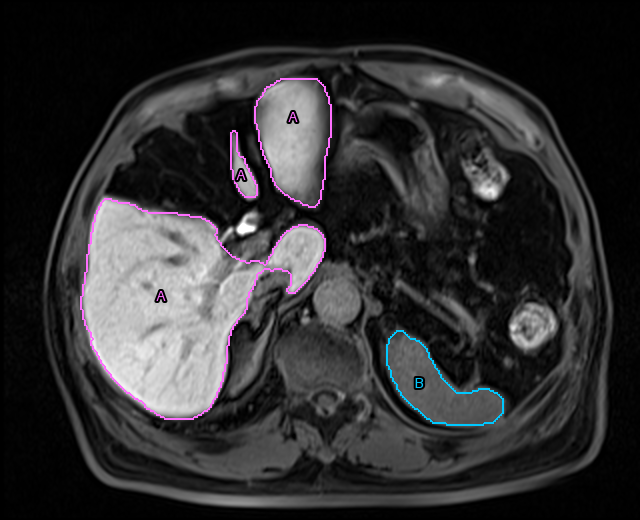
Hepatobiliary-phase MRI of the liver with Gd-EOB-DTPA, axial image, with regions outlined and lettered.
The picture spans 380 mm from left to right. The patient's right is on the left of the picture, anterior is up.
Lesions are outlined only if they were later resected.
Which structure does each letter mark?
A: liver
B: spleen